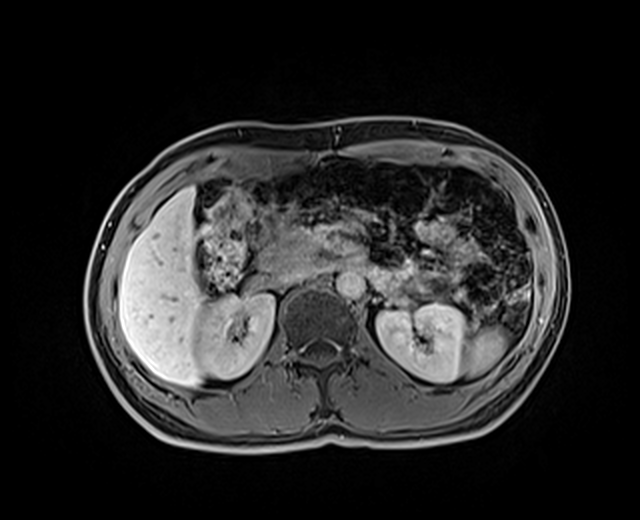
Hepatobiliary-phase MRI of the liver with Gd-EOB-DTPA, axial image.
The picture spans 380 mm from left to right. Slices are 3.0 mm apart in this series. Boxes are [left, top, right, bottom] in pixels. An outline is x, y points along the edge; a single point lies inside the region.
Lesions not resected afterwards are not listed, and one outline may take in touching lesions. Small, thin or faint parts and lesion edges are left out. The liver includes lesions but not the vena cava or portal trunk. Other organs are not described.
The liver occupies [118, 186, 201, 385]. The spleen occupies [468, 328, 507, 377]. The right paraspinal muscle group (erector spinae) is seen at [194, 368, 317, 431]. The left paraspinal muscle group (erector spinae) is seen at [330, 372, 461, 427].
No lesion that was later resected is cut by this slice.